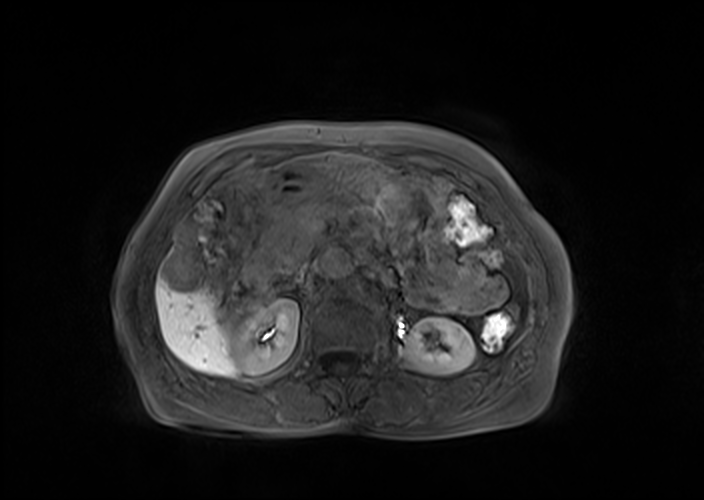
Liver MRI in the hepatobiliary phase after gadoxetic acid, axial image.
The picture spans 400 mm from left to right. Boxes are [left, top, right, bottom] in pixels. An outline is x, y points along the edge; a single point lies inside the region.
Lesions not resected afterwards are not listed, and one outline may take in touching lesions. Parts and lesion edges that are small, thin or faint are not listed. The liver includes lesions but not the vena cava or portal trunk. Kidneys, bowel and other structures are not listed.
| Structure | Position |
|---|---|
| liver | outline 178,242 189,244 201,256 213,307 235,368 231,377 194,369 182,363 166,345 156,307 156,282 160,266 |
| right paraspinal musculature | (298, 400) |
| left paraspinal musculature | outline 384,372 423,378 428,384 448,378 477,378 481,393 455,415 422,415 397,423 372,423 368,421 362,400 352,399 352,388 358,382 373,380 |
| lesion | outline 182,246 197,250 199,263 203,271 201,272 201,281 193,291 174,293 162,281 160,270 164,262; 28 mm across on this slice; darker than the surrounding parenchyma |